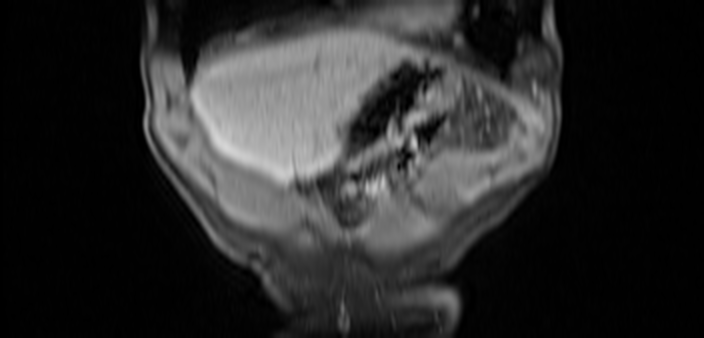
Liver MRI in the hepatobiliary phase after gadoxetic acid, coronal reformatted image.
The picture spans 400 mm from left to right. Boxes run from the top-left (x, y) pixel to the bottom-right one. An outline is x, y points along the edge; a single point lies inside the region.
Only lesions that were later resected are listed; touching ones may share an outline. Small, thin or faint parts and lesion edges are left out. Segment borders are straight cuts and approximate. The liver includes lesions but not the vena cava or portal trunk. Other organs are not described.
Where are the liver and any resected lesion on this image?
The liver lies at (190, 32) to (419, 184).